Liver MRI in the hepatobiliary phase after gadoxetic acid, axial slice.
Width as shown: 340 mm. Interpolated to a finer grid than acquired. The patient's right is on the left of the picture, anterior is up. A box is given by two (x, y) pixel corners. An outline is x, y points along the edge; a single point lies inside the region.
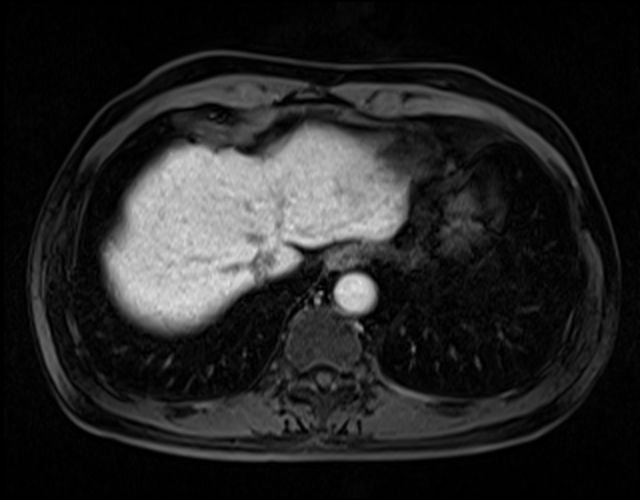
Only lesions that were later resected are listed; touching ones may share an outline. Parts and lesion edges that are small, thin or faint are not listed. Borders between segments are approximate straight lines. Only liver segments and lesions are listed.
Segment I: (266, 242)-(299, 273). Segment II occupies (274, 126)-(403, 245). Segment IV occupies outline (184, 146) (201, 146) (212, 152) (233, 150) (250, 158) (275, 154) (279, 241) (260, 247) (247, 235) (148, 175) (168, 152). Segment VII occupies outline (228, 268) (247, 268) (251, 281) (213, 313) (191, 325) (170, 327) (148, 321) (130, 311) (116, 291) (116, 284) (169, 280). Segment VIII lies at outline (146, 174) (247, 236) (261, 249) (247, 267) (114, 283) (106, 263) (106, 250) (124, 225) (130, 192).
This slice passes through no resected lesion.